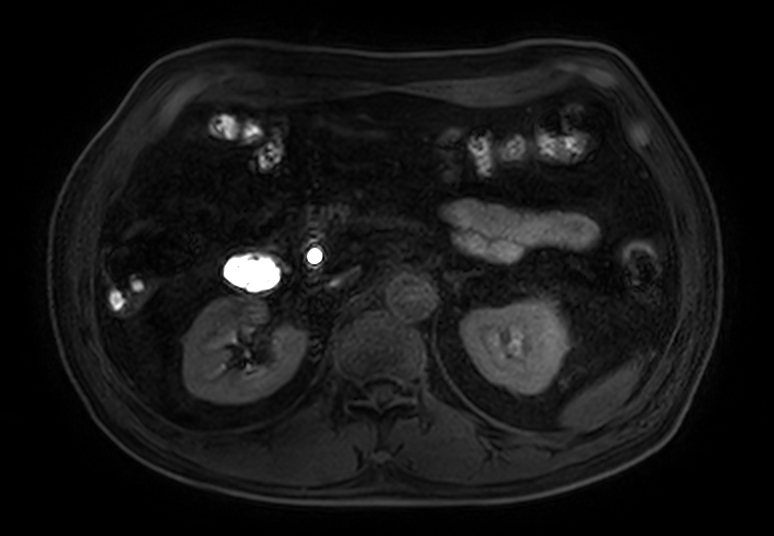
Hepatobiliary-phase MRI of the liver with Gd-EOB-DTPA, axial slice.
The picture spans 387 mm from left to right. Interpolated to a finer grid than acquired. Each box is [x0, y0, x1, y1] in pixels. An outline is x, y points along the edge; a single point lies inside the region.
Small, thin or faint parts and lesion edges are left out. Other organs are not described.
{"spleen": "outline 630,360 641,364 641,375 631,397 615,413 587,425 570,423 564,417 566,408 584,390 595,388 606,374", "right paraspinal muscle group (erector spinae)": "outline 314,402 321,402 331,414 336,432 350,424 367,424 375,434 369,451 357,454 353,473 302,483 230,471 210,463 206,454 212,446 271,432", "left paraspinal muscle group (erector spinae)": "outline 424,394 471,418 475,431 492,448 531,444 551,454 551,461 527,473 501,475 434,477 416,471 392,449 390,430 398,420 426,423"}